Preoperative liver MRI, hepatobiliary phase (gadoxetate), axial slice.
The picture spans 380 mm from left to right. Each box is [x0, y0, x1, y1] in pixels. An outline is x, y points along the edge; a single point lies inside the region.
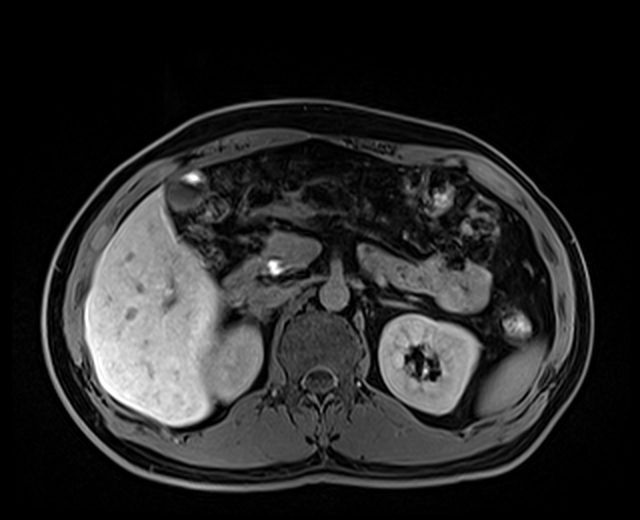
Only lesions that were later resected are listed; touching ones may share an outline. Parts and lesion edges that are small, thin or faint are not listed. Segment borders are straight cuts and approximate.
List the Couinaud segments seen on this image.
Segments V and VI.
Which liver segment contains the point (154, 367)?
Segment VI.
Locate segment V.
[86, 198, 215, 329].
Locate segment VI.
[86, 312, 215, 425].